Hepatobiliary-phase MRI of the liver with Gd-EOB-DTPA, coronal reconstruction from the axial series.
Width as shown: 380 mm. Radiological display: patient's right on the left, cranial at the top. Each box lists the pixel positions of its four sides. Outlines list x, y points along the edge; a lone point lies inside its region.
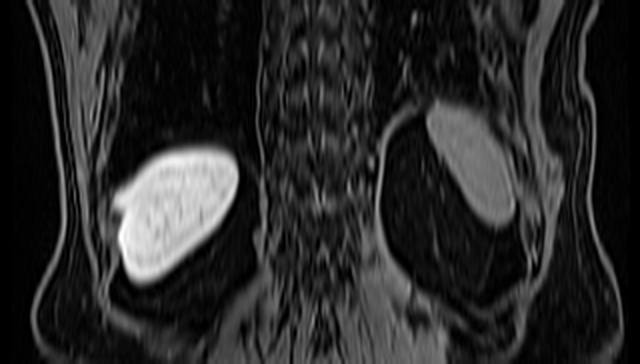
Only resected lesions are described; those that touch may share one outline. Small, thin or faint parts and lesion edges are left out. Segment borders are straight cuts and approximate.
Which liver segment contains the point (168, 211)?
Segment 6.
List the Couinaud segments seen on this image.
Segments 6 and 7.